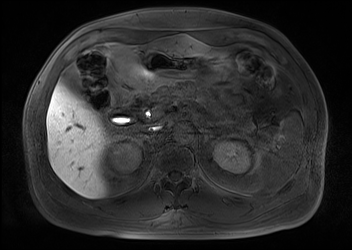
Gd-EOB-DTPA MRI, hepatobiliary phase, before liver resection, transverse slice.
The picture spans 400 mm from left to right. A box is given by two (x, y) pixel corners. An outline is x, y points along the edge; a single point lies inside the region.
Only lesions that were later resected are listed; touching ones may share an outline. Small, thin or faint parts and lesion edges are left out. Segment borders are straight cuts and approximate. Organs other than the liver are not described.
{"S5": "(46, 80)-(104, 165)", "S6": "outline (99, 151) (98, 169) (106, 186) (106, 192) (100, 197) (90, 198) (78, 193) (63, 181) (52, 166)"}
This slice passes through no resected lesion.